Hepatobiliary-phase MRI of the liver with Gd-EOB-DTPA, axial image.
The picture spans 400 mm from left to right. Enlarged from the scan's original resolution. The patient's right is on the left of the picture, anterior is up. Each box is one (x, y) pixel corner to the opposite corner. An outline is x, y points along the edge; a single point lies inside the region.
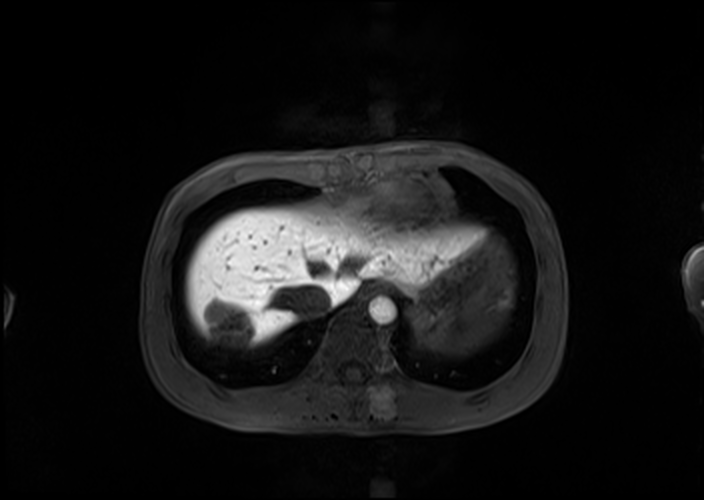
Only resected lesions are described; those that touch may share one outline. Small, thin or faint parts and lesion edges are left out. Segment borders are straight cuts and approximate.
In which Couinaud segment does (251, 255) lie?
Segment VIII.
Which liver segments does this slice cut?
Segments I, II, IV, VII and VIII.
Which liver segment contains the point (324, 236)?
Segment IV.
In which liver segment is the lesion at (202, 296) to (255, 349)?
Segment VII.
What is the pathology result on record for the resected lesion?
Teratoma.